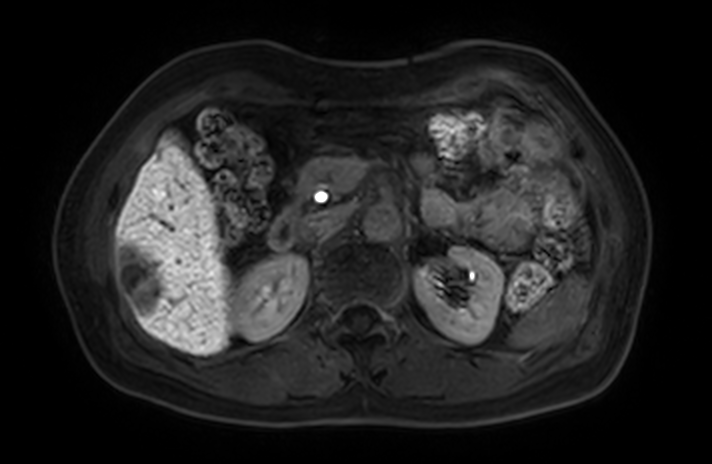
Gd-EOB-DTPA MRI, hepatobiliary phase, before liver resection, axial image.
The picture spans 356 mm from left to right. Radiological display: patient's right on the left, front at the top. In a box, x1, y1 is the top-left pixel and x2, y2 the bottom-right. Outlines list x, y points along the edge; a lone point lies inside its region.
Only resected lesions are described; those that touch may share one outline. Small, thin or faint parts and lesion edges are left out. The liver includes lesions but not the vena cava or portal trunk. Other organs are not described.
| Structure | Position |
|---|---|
| liver | x1=116 y1=140 x2=227 y2=353 |
| spleen | outline 568,282 577,282 579,289 583,290 571,323 559,335 542,341 541,345 514,345 514,326 520,320 529,318 538,306 543,306 554,295 556,288 |
| right paraspinal muscle group | x1=214 y1=346 x2=357 y2=401 |
| left paraspinal muscle group | x1=374 y1=340 x2=519 y2=397 |
| hepatic lesion | x1=118 y1=244 x2=163 y2=315; measuring 38 mm on this slice; hypointense relative to the liver |